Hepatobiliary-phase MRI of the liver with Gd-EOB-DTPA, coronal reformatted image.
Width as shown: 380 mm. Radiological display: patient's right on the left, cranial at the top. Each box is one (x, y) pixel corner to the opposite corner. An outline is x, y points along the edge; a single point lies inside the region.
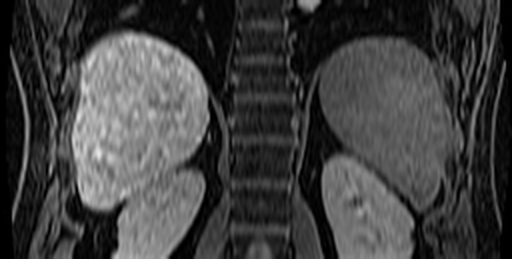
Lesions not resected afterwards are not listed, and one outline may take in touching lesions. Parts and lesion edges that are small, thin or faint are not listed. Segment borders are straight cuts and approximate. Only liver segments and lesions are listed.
Segment VI: outline 81,97 206,97 207,124 199,144 180,165 168,173 153,177 129,197 117,201 111,209 90,209 80,197 78,167 72,144 74,122. Segment VII lies at outline 117,32 140,32 142,36 154,36 156,40 162,40 165,45 177,49 201,74 207,90 205,96 82,96 80,82 82,65 86,57 99,40 115,36.
No resected lesion lies on this slice.